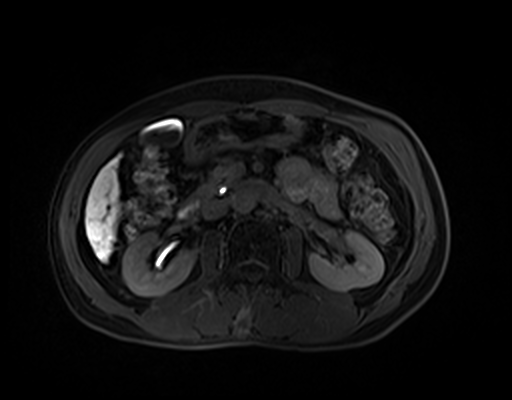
Hepatobiliary-phase MRI of the liver with Gd-EOB-DTPA, axial slice.
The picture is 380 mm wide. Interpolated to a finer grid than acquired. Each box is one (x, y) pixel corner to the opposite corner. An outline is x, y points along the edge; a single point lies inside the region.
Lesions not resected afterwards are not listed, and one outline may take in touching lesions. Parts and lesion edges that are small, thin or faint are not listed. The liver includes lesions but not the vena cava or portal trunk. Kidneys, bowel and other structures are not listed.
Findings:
- Liver: (86, 158) to (117, 259)
- Right paraspinal muscle group: (144, 292) to (245, 335)
- Left paraspinal muscle group: (258, 294) to (359, 337)